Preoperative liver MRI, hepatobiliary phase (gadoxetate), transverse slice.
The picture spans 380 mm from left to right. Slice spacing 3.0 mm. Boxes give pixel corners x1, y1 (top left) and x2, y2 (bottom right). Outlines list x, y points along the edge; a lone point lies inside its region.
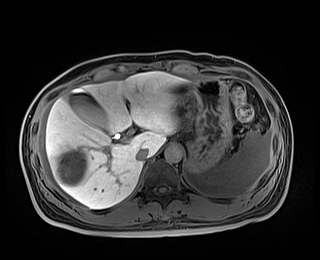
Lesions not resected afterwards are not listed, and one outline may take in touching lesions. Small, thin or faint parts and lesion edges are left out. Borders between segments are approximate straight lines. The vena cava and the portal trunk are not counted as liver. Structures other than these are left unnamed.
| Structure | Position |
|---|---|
| liver | x1=46 y1=71 x2=183 y2=208 |
| spleen | outline 250,130 253,130 259,134 259,150 248,167 238,177 228,183 212,184 203,182 202,178 204,175 219,165 224,159 226,158 229,160 239,150 247,136 248,131 |
| hepatic lesion | x1=54 y1=148 x2=89 y2=187; lying in segment VI, extending into segment V; longest diameter 49 mm here; hypointense to the surrounding liver |